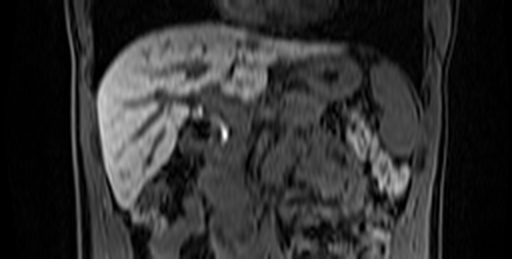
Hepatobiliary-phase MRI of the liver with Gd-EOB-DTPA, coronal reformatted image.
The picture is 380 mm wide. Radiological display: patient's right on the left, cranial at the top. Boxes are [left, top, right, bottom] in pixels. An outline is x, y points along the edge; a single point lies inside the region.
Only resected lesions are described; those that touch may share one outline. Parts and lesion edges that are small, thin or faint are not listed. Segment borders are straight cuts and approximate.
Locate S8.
Outline 171,24 203,25 203,84 200,88 189,88 186,92 100,92 104,74 122,49 126,49 139,36 155,32 157,28 169,28.
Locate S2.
Outline 242,33 246,40 308,40 311,45 341,45 341,51 336,52 334,56 276,56 267,65 265,72 253,60 238,59.
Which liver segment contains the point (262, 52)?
S2.
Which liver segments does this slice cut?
S1, S2, S4, S5 and S8.